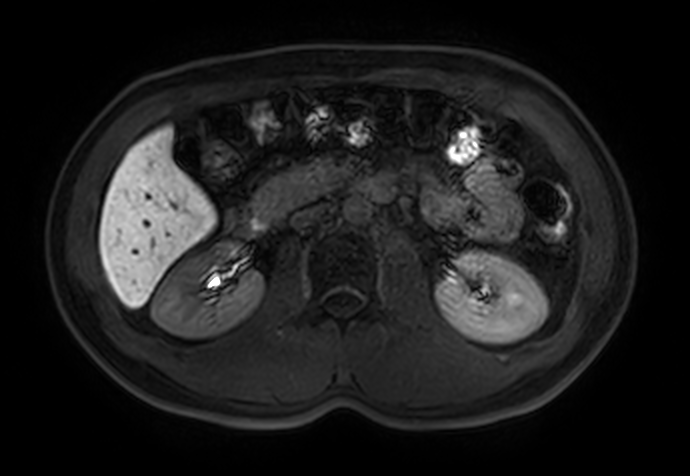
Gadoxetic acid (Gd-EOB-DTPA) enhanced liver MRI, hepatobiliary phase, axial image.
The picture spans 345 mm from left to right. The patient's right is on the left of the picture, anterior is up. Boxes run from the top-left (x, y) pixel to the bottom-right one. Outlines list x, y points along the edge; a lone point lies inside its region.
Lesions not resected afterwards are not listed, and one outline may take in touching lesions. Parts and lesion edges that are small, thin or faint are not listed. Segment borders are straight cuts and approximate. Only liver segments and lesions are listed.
Segment V lies at (149, 195). Segment VI is seen at (134, 263).
This slice passes through no resected lesion.